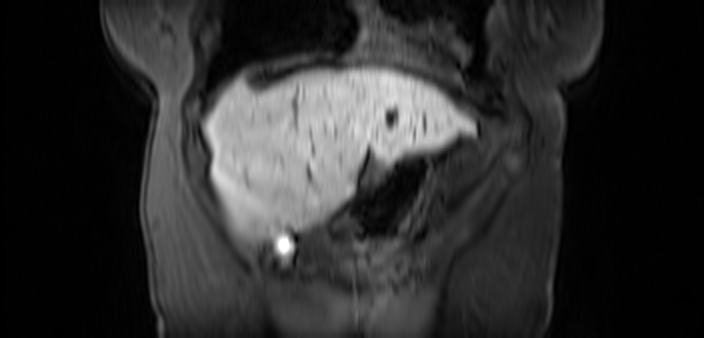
Preoperative liver MRI, hepatobiliary phase (gadoxetate), coronal reformat.
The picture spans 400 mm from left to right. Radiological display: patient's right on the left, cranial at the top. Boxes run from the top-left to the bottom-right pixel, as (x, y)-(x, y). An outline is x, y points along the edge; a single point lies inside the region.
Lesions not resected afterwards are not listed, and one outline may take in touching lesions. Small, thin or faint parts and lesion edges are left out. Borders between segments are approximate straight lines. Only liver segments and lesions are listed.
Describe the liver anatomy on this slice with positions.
Segment 2 occupies outline (346, 69) (396, 69) (411, 79) (424, 79) (439, 95) (446, 95) (457, 111) (465, 112) (467, 120) (473, 122) (475, 135) (468, 142) (363, 142) (348, 104). Segment 3 lies at outline (370, 143) (453, 143) (453, 146) (433, 149) (435, 153) (446, 153) (447, 157) (424, 157) (422, 152) (413, 152) (411, 157) (399, 157) (390, 168) (381, 168) (372, 157). Segment 4: outline (339, 69) (345, 69) (351, 120) (359, 128) (361, 141) (369, 143) (361, 154) (365, 162) (357, 170) (359, 178) (351, 199) (326, 221) (256, 231) (260, 194) (258, 95) (266, 95) (283, 79) (296, 79) (299, 74) (336, 74). Segment 5 occupies outline (216, 180) (257, 180) (257, 225) (248, 237) (241, 237) (236, 230) (234, 217) (230, 215) (232, 207) (220, 194). Segment 8: outline (230, 85) (247, 85) (259, 101) (257, 179) (213, 179) (210, 172) (212, 149) (206, 135) (208, 112) (216, 109).
No lesion that was later resected is cut by this slice.